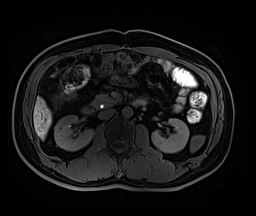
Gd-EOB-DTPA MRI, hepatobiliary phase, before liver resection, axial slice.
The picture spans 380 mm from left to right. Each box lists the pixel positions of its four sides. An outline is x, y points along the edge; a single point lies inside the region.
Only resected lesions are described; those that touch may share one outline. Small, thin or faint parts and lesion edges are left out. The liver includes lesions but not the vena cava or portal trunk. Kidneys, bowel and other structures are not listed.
The liver lies at left=34, top=97, right=50, bottom=138. The spleen lies at left=190, top=136, right=204, bottom=151. The right paraspinal muscle group occupies left=67, top=153, right=115, bottom=179. The left paraspinal muscle group is seen at left=122, top=151, right=174, bottom=180.